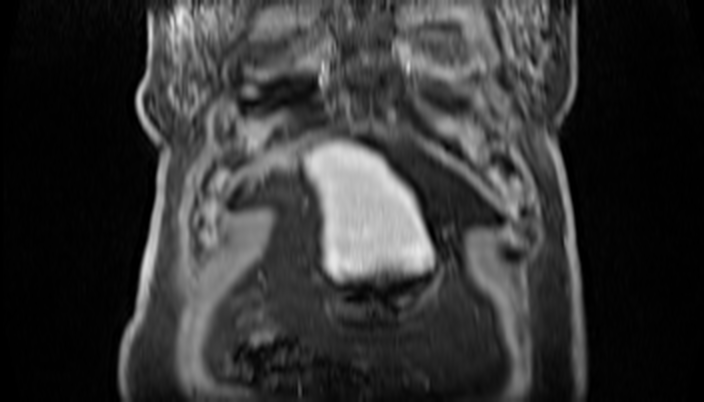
Gd-EOB-DTPA MRI, hepatobiliary phase, before liver resection, coronal reformat.
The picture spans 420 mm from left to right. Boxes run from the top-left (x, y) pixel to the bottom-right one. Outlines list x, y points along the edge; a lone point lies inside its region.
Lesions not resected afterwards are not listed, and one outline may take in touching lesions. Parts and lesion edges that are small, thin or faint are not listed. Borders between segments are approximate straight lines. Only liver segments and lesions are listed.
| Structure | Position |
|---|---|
| segment II | outline 320,146 358,146 391,169 387,175 307,175 304,169 306,156 311,151 318,151 |
| segment III | outline 310,176 394,176 413,192 417,214 423,217 421,224 433,247 435,264 326,270 322,264 326,247 320,239 324,212 320,209 322,202 316,199 320,192 |
This slice passes through no resected lesion.